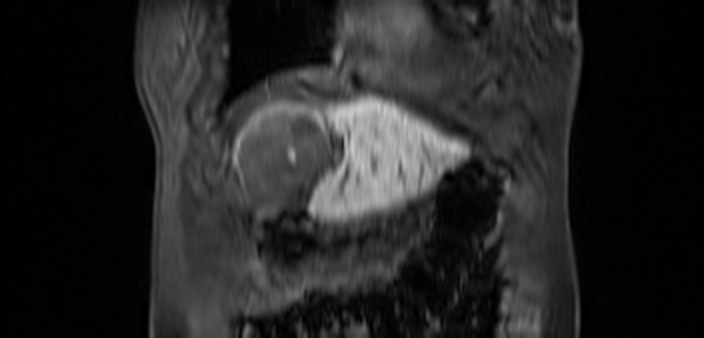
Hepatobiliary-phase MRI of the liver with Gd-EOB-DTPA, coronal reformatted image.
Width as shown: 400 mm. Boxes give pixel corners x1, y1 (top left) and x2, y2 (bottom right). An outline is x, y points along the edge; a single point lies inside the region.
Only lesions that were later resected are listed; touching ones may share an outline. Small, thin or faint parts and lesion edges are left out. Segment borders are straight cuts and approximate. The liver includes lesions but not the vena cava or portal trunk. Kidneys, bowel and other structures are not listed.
Located structures:
- Liver: outline 363,95 422,116 453,143 465,138 469,157 445,168 423,194 370,216 313,216 308,209 312,191 325,173 304,179 294,200 245,200 238,194 234,138 255,111 273,100 324,111
- Liver lesion: outline 273,100 290,100 293,106 310,106 333,138 327,149 331,157 324,173 317,173 314,179 304,179 297,186 294,200 247,200 236,188 240,172 236,138 244,135 240,128; in segment 4; measuring 64 mm on this slice; hypointense relative to the liver